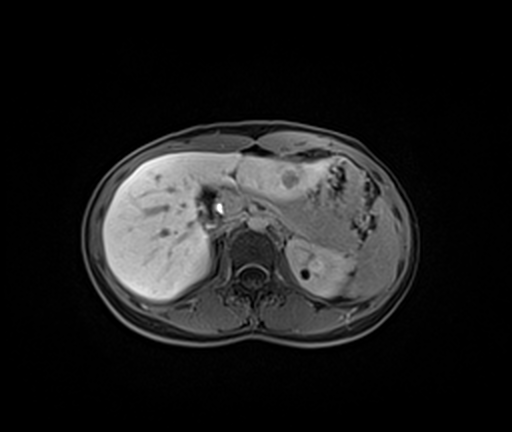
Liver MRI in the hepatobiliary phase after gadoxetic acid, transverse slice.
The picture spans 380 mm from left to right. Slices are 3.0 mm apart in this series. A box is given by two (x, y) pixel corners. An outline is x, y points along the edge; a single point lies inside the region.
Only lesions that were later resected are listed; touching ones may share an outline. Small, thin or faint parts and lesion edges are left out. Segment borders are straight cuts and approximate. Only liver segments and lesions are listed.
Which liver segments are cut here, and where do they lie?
Segment III lies at (277, 178). Segment IV: (203, 168). Segment V is seen at (159, 197). Segment VI is seen at (158, 265). Focal liver lesion: (282, 170)-(299, 189), lying in segment III, longest diameter 15 mm here, hypointense relative to the liver.